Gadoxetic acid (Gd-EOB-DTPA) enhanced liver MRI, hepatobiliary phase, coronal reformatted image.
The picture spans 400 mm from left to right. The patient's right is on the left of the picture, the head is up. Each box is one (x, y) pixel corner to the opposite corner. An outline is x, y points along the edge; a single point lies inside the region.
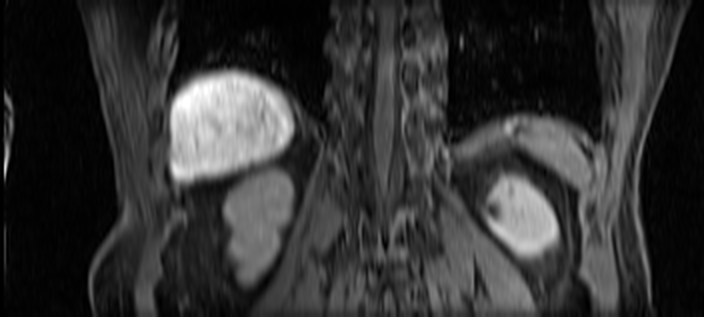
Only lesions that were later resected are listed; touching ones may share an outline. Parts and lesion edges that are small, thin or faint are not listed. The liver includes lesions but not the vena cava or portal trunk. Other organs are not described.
{"liver": "outline 205,74 250,74 253,79 260,79 263,85 269,85 271,90 283,96 289,112 291,135 275,157 265,157 262,163 247,163 244,168 233,168 230,173 205,173 202,179 175,179 172,172 172,107 180,91", "spleen": "outline 534,122 549,122 551,127 556,127 565,137 571,138 573,146 579,149 583,165 580,184 575,184 572,179 565,179 556,168 543,163 536,152 518,141 519,137 524,137 532,130"}
This slice passes through no resected lesion.